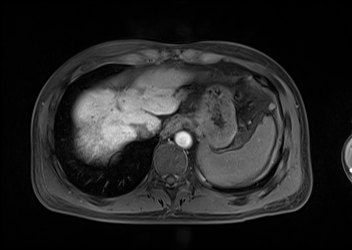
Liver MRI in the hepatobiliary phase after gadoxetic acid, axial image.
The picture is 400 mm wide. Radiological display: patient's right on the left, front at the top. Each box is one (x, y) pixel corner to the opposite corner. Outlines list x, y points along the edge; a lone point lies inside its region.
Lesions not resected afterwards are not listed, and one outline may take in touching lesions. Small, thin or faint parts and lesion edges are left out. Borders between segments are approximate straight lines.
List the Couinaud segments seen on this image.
Segments I, II, IV, VII and VIII.
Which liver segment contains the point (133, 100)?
Segment IV (left medial section).
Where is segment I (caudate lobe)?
(143, 115) to (160, 130).
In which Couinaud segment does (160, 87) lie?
Segment II (left lateral section, superior).
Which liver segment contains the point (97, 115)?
Segment VIII (right anterior section, superior).